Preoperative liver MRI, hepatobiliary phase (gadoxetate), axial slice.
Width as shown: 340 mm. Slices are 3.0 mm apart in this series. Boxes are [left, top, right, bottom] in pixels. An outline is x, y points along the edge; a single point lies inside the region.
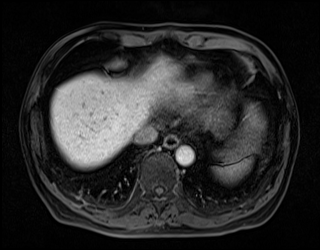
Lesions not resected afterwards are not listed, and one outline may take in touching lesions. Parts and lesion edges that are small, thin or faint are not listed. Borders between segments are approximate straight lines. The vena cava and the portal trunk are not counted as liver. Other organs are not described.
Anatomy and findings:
- Liver: [52, 58, 191, 165]
- Spleen: outline 249,157 251,157 253,159 253,163 250,166 248,170 234,182 228,182 221,180 212,170 212,168 214,166 222,168 226,166 234,165 239,163 244,159 247,159
No resected lesion lies on this slice.